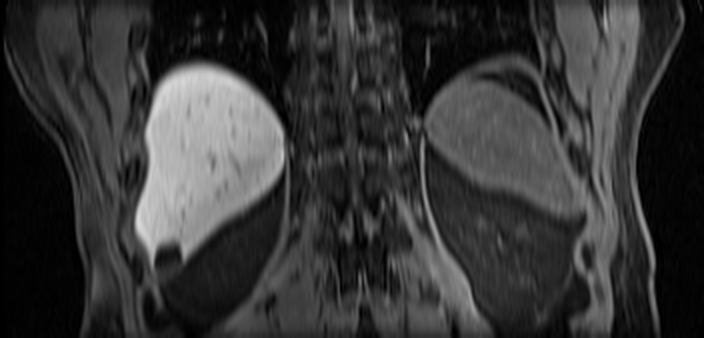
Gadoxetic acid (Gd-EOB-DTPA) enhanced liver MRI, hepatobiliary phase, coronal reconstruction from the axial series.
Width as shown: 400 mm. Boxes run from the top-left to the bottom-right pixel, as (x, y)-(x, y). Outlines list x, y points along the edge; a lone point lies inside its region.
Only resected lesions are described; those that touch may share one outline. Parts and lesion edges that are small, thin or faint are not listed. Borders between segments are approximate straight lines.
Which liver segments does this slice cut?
Couinaud segments VI and VII.
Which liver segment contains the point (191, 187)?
Couinaud segment VI.
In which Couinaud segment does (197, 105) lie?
Couinaud segment VII.
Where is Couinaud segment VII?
Outline (191, 63) (204, 63) (207, 69) (222, 69) (225, 74) (234, 74) (249, 85) (267, 101) (277, 117) (283, 142) (147, 142) (146, 128) (158, 85) (167, 74) (172, 74) (175, 69) (188, 69).